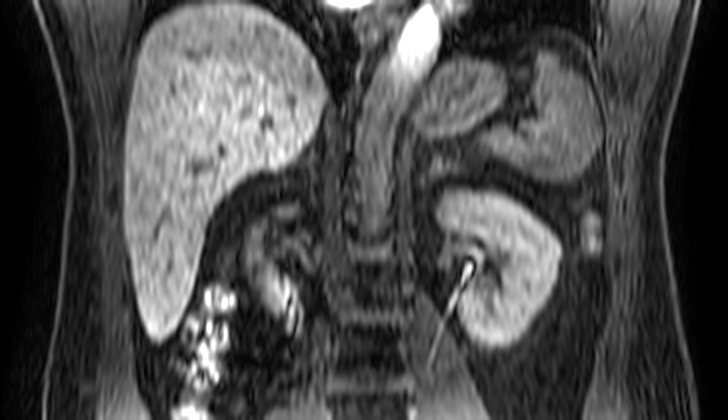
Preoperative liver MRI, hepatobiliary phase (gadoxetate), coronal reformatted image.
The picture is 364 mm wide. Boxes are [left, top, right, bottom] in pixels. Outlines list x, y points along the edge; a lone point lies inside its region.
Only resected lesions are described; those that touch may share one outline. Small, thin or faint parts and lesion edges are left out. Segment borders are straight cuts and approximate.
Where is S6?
Outline 128,124 315,124 292,159 280,167 247,171 213,205 205,221 191,290 173,330 164,339 153,339 148,334 126,238 124,165.
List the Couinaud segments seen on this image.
S6 and S7.
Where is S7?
[128, 0, 325, 123].
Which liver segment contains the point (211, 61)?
S7.
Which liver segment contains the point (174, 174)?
S6.